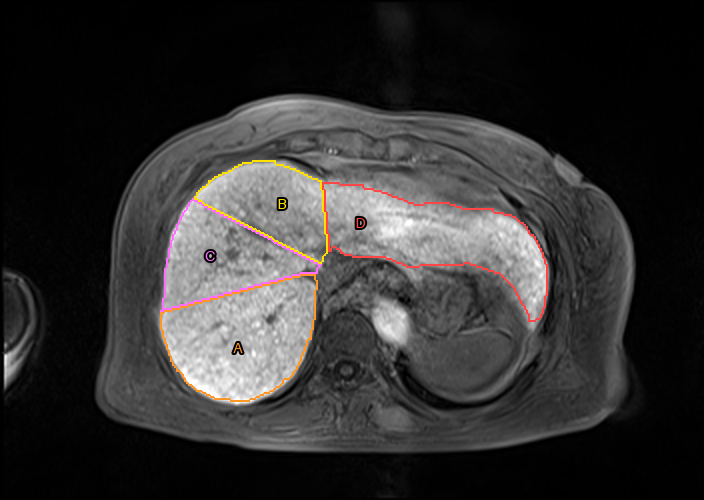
Liver MRI in the hepatobiliary phase after gadoxetic acid, axial image, with lettered outlines.
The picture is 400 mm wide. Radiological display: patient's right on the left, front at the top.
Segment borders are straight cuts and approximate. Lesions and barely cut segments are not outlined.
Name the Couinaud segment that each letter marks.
A: segment 7
B: segment 4
C: segment 8
D: segment 2